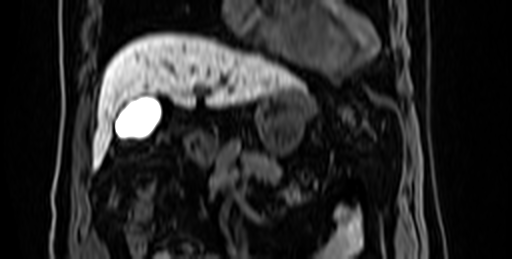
Gadoxetic acid (Gd-EOB-DTPA) enhanced liver MRI, hepatobiliary phase, coronal reformatted image.
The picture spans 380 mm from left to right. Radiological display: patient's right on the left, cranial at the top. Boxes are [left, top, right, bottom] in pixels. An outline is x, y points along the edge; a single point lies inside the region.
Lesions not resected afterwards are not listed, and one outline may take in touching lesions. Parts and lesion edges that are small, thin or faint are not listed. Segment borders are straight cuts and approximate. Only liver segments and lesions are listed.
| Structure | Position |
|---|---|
| S2 | outline 211,40 223,49 233,49 235,53 255,53 265,61 273,61 275,65 281,65 302,81 305,87 206,88 206,57 |
| S3 | outline 212,89 279,89 279,91 269,92 266,96 257,96 254,100 243,100 241,104 223,104 221,108 212,108 210,104 206,104 206,98 212,95 |
| S4 | outline 155,32 186,32 188,36 202,36 209,41 205,57 205,88 197,84 191,90 195,98 191,108 176,104 170,96 160,92 132,96 136,65 130,45 |
| S5 | outline 99,105 116,105 117,108 111,118 111,136 109,138 109,144 99,164 95,165 94,138 98,128 |
| S8 | outline 126,45 129,45 129,51 135,65 131,96 118,105 100,104 102,82 106,69 110,61 118,55 120,49 124,49 |